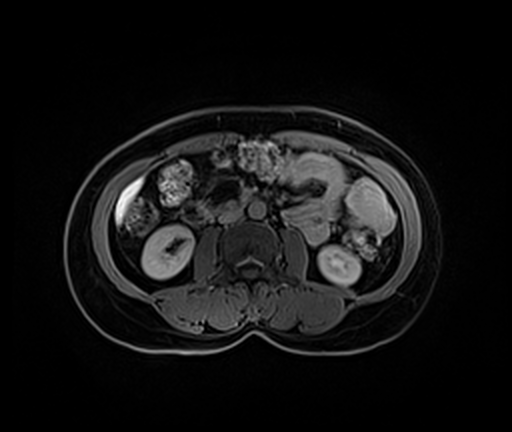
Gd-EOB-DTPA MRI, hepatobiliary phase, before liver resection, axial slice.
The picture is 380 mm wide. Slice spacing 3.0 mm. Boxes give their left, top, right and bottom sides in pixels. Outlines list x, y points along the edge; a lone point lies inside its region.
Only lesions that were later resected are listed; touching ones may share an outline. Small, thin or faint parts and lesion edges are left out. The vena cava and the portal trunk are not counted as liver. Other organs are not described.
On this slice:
- Liver: outline (136, 180) (141, 180) (141, 185) (139, 186) (139, 189) (131, 196) (131, 199) (125, 204) (125, 207) (123, 208) (123, 211) (121, 212) (121, 217) (119, 219) (116, 219) (116, 206) (118, 205) (118, 200) (120, 199) (122, 192) (130, 184) (133, 184)
- Right paraspinal muscle group: outline (230, 290) (245, 292) (249, 302) (247, 309) (237, 312) (243, 317) (231, 329) (216, 329) (207, 321) (198, 319) (195, 325) (201, 331) (188, 331) (176, 325) (164, 313) (166, 300) (216, 292) (227, 294)
- Left paraspinal muscle group: outline (262, 290) (275, 292) (278, 296) (284, 292) (301, 292) (322, 300) (341, 298) (343, 315) (323, 331) (304, 331) (301, 319) (296, 319) (287, 329) (278, 329) (264, 321) (264, 312) (260, 309)